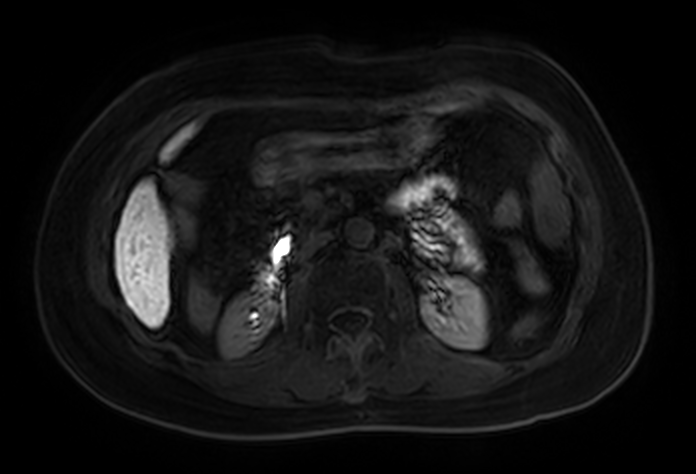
Preoperative liver MRI, hepatobiliary phase (gadoxetate), axial slice.
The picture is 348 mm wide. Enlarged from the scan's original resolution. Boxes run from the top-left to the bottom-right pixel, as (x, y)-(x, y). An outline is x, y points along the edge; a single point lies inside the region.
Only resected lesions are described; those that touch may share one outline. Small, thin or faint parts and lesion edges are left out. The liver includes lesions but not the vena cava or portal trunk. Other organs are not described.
{"liver": "(116, 178)-(167, 325)", "spleen": "(530, 160)-(569, 243)", "right back muscle group (paraspinal)": "(302, 371)", "left back muscle group (paraspinal)": "(366, 336)-(501, 397)"}